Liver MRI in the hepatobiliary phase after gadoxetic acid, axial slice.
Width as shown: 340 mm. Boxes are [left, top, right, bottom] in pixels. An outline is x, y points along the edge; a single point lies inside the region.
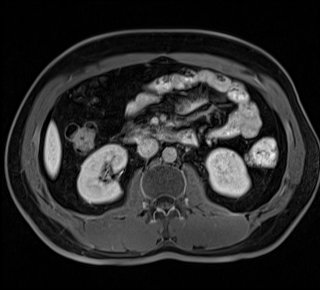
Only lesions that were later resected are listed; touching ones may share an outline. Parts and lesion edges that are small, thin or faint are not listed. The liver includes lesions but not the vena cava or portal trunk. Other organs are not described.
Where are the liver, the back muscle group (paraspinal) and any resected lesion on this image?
The liver is seen at [45, 123, 59, 174]. Right back muscle group (paraspinal): [82, 216, 161, 250]. The left back muscle group (paraspinal) is seen at [170, 213, 247, 248].
This slice passes through no resected lesion.